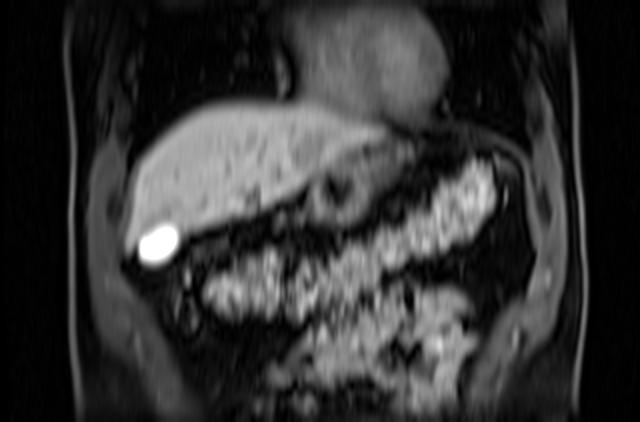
Hepatobiliary-phase MRI of the liver with Gd-EOB-DTPA, coronal reformatted image.
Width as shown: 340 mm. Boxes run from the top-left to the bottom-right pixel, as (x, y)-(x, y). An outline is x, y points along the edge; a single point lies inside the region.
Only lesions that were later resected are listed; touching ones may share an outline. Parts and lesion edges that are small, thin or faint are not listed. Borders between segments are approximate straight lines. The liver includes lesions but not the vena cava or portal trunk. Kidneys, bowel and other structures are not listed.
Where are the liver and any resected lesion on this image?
Liver: outline (207, 106) (320, 106) (341, 119) (382, 125) (385, 136) (343, 151) (325, 166) (318, 190) (299, 184) (270, 203) (257, 197) (240, 217) (201, 223) (198, 230) (187, 230) (176, 217) (135, 223) (142, 159) (175, 125). Liver lesion: outline (301, 132) (310, 132) (313, 138) (323, 140) (321, 150) (325, 153) (327, 163) (325, 183) (318, 190) (312, 184) (305, 184) (304, 179) (298, 176) (296, 166) (290, 163), located in segment II with extension into segment III, 32 mm across on this slice.